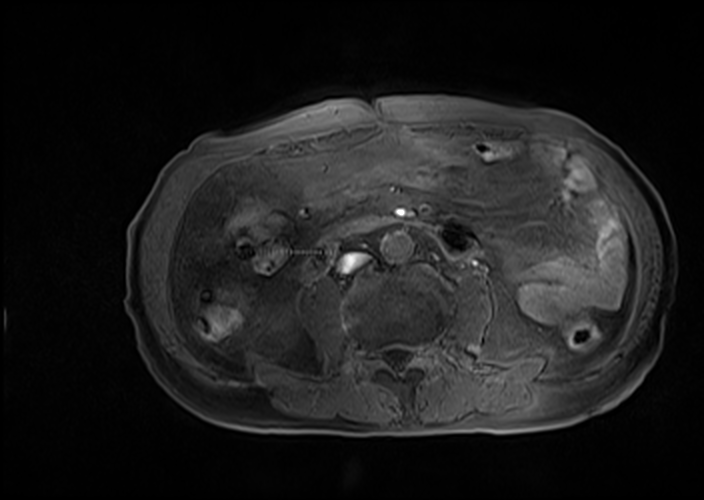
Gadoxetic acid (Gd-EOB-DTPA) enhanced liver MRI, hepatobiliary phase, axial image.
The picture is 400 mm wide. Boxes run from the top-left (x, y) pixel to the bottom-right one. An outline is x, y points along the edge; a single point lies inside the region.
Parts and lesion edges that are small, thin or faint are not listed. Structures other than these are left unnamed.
The right paraspinal muscle group is seen at (361, 403). Left paraspinal muscle group: (461, 394).